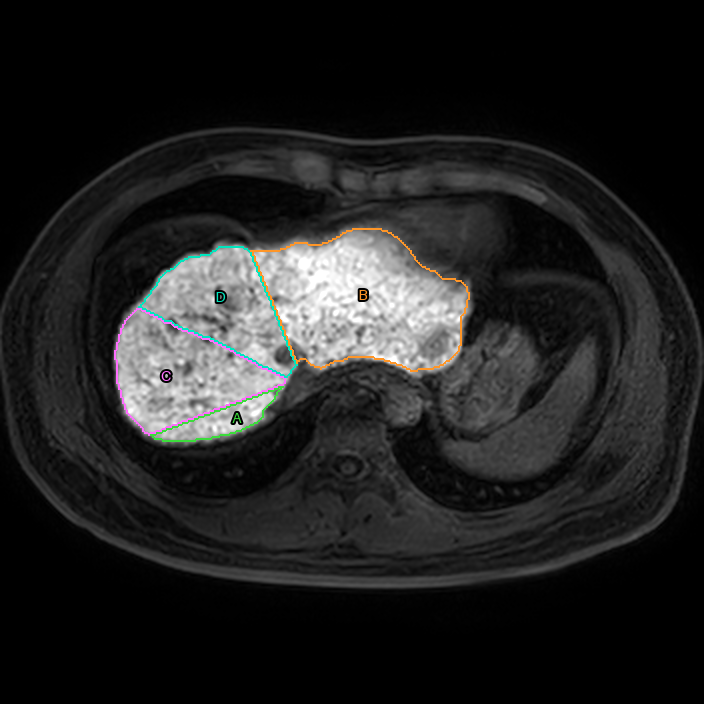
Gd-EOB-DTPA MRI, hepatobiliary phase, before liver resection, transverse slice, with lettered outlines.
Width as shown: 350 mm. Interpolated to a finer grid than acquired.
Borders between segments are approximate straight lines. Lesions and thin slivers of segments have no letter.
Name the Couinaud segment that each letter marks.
A: segment VII
B: segment II
C: segment VIII
D: segment IV